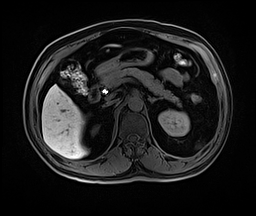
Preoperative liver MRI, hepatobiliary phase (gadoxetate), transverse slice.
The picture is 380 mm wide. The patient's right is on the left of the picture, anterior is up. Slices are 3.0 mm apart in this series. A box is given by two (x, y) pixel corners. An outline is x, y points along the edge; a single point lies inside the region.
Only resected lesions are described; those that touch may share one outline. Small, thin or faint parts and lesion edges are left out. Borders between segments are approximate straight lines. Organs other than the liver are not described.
{"segment III (left lateral section, inferior)": "outline (107, 44) (119, 44) (120, 46) (104, 46) (102, 48) (101, 48) (104, 45)", "segment V (right anterior section, inferior)": "outline (56, 84) (64, 93) (67, 94) (66, 95) (73, 101) (74, 104) (81, 111) (82, 122) (43, 131) (42, 109) (44, 99) (51, 88)", "segment VI (right posterior section, inferior)": "outline (82, 123) (82, 132) (80, 137) (80, 146) (86, 153) (80, 157) (68, 157) (59, 152) (56, 152) (47, 144) (44, 139) (43, 132) (45, 131)"}
No resected lesion lies on this slice.